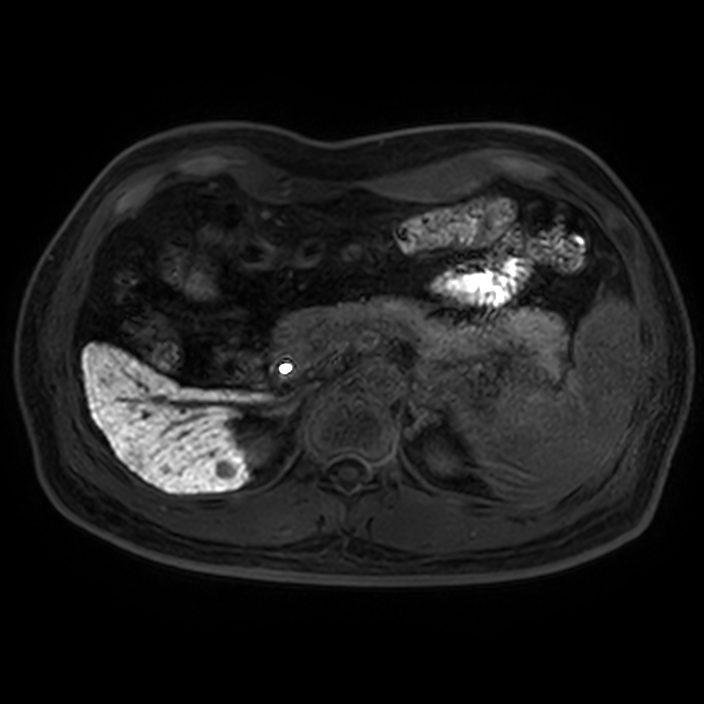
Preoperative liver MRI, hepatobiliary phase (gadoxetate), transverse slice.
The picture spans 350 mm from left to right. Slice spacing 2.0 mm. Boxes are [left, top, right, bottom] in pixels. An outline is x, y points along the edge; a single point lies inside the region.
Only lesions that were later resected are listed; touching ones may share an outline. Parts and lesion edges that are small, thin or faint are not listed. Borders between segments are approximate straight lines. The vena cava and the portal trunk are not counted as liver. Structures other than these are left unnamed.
The liver is seen at outline 90,344 113,348 140,366 196,390 237,390 277,398 271,403 240,405 235,408 239,419 228,415 225,420 225,427 233,434 251,470 249,477 241,485 217,493 178,493 142,479 116,453 92,413 82,367 84,350. The spleen is seen at outline 608,300 623,302 635,326 635,379 611,449 561,495 541,501 502,495 472,449 470,426 493,420 530,378 559,390 574,371 580,326 592,308. The right paraspinal musculature lies at outline 300,484 315,486 343,502 345,517 329,535 322,533 324,522 320,519 317,533 305,539 236,543 180,531 168,521 172,510 235,510 280,488. Left paraspinal musculature: outline 402,490 445,498 465,508 476,520 509,518 519,524 519,533 501,547 457,551 430,551 384,543 367,533 358,535 358,502 364,496 377,494 388,508 395,508.